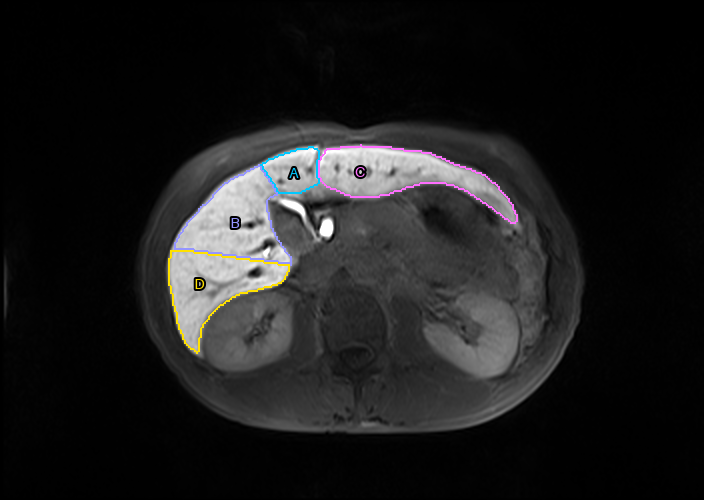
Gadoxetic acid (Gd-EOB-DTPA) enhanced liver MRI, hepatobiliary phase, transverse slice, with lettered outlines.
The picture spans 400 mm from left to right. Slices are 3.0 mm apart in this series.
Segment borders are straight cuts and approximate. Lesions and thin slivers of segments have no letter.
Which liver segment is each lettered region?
A: Couinaud segment IV
B: Couinaud segment V
C: Couinaud segment III
D: Couinaud segment VI